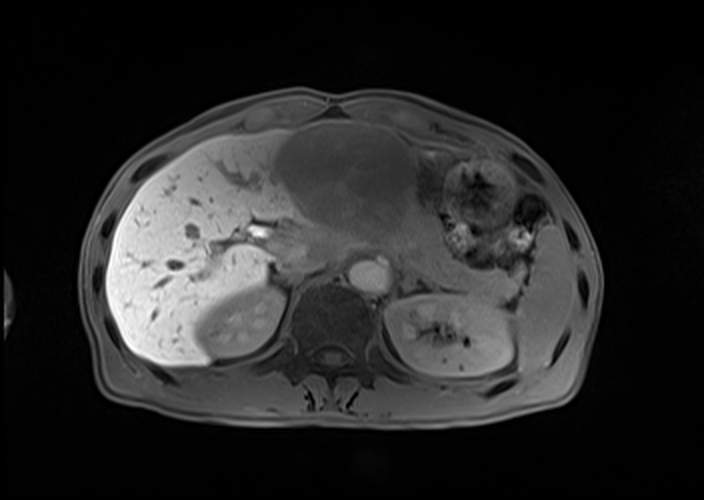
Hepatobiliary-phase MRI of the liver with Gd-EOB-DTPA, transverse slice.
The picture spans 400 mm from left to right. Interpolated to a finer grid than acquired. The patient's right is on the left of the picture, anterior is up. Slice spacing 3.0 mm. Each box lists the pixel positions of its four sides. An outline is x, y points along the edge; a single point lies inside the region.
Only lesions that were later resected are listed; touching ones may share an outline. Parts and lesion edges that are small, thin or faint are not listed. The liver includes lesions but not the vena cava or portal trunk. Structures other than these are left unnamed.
Anatomy and findings:
- Liver: outline (320, 118) (367, 120) (397, 132) (419, 150) (417, 205) (401, 235) (372, 247) (296, 223) (285, 213) (265, 219) (254, 215) (245, 237) (271, 254) (269, 279) (222, 297) (199, 320) (195, 343) (209, 363) (160, 365) (132, 353) (108, 305) (106, 268) (114, 232) (138, 190) (202, 140) (307, 126)
- Spleen: left=516, top=228, right=565, bottom=363
- Right paraspinal muscle group (erector spinae): (262, 391)
- Left paraspinal muscle group (erector spinae): (384, 397)
- Lesion: left=274, top=120, right=419, bottom=247; measuring 86 mm on this slice; hypointense to the surrounding liver